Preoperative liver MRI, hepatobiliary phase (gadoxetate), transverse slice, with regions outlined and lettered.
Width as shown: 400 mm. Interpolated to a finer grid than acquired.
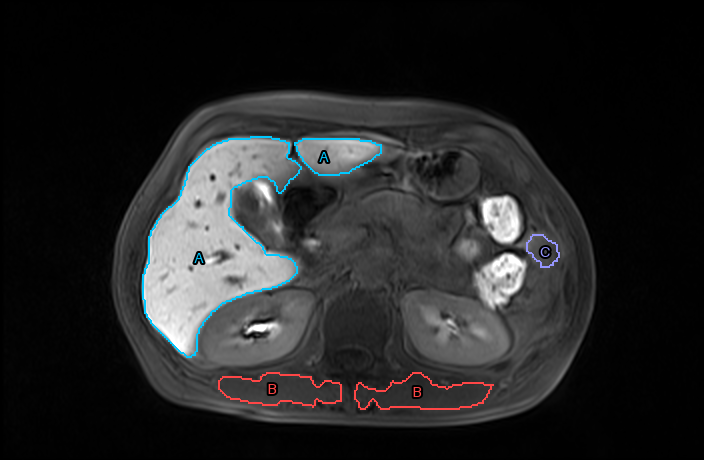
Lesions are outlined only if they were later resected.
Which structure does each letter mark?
A: liver
B: paraspinal muscle group (erector spinae)
C: spleen